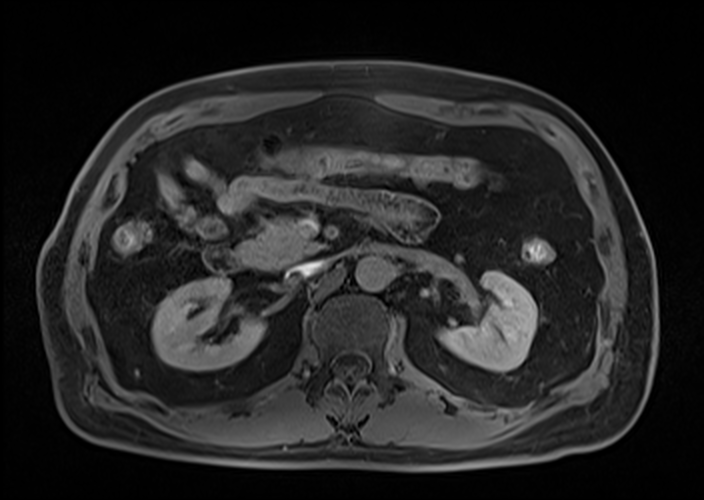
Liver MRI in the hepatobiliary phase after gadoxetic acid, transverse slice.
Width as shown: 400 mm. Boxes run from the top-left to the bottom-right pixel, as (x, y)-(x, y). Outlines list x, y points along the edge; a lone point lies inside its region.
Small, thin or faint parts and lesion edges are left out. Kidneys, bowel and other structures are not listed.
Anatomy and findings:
- Right paraspinal muscle group (erector spinae): (190, 390)-(341, 445)
- Left paraspinal muscle group (erector spinae): (354, 390)-(503, 445)